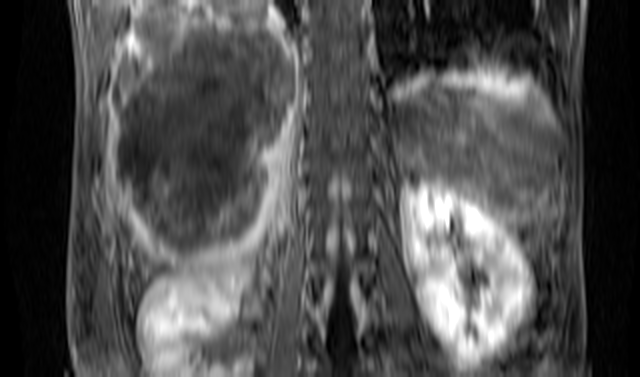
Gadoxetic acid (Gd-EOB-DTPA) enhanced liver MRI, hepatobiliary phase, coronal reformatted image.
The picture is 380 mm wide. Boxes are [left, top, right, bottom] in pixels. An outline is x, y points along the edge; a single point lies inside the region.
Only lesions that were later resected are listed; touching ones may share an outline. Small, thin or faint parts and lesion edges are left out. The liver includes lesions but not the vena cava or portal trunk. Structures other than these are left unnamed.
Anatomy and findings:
- Liver: box [100, 0, 299, 276] and point (488, 79)
- Spleen: [394, 106, 561, 205] and [528, 218, 565, 235]
- Liver lesion: [108, 0, 297, 258]; 164 mm across on this slice; darker than the surrounding parenchyma